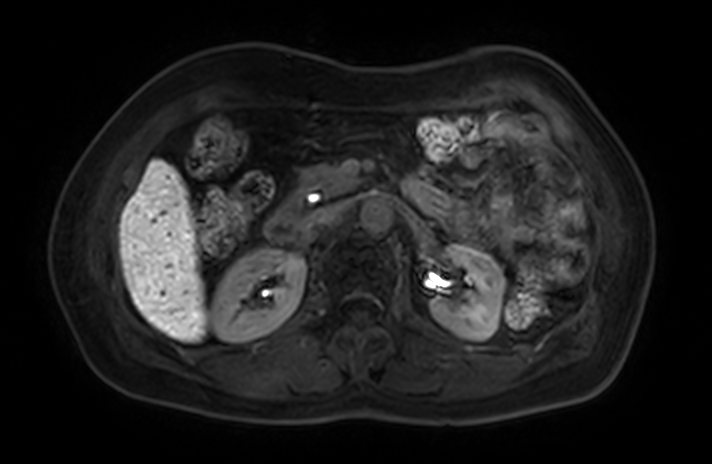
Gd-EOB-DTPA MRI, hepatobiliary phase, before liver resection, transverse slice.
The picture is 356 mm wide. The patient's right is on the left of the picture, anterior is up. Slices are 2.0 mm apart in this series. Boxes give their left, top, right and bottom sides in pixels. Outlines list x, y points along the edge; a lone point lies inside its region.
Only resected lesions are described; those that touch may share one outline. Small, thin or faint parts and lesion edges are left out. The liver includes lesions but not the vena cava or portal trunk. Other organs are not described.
{"liver": "left=120, top=160, right=203, bottom=341", "right paraspinal muscle group": "left=210, top=338, right=355, bottom=397", "left paraspinal muscle group": "left=378, top=336, right=525, bottom=393"}
No lesion that was later resected is cut by this slice.